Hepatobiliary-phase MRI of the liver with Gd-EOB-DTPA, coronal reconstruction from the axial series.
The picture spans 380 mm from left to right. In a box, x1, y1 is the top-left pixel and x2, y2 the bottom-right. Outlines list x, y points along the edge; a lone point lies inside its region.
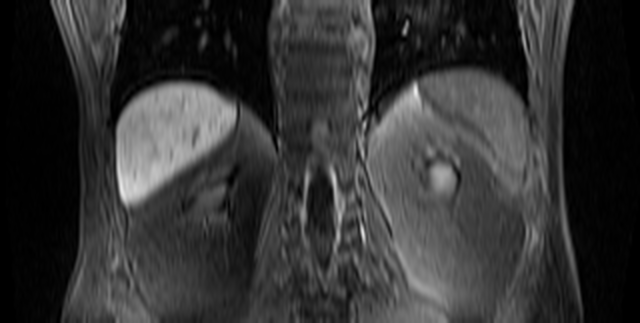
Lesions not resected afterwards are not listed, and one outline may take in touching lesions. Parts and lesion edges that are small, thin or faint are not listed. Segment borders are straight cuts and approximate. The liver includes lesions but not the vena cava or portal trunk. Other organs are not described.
{"liver": "x1=116 y1=81 x2=235 y2=201", "spleen": "outline 454,66 500,76 501,84 519,97 527,137 522,171 507,171 502,160 492,160 496,152 482,125 464,115 443,115 420,94 421,76"}
No resected lesion lies on this slice.